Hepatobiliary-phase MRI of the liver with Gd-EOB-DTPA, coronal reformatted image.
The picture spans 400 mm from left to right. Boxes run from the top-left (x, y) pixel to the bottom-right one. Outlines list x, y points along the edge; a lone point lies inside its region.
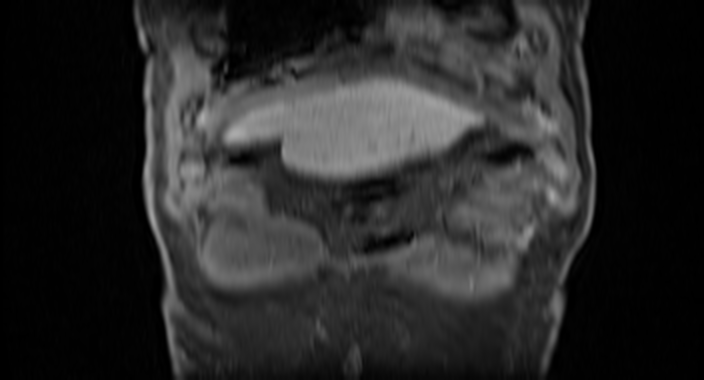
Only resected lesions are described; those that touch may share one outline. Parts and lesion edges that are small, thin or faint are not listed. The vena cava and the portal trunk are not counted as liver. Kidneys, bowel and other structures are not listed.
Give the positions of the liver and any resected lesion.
The liver occupies (224, 79) to (489, 178).